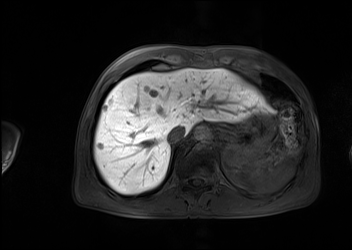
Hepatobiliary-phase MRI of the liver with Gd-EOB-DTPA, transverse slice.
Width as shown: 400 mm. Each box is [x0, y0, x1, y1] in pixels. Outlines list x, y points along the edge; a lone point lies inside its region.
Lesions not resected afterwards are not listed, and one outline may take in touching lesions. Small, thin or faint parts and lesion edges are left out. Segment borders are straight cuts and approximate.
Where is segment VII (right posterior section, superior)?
Outline 166,137 170,149 167,168 160,182 149,189 136,193 122,193 116,190 105,179 96,162 96,159.
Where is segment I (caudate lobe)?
Outline 187,113 192,113 197,118 198,121 192,126 186,135 184,136 185,128 178,124 178,120 180,117.
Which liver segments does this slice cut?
Segments I, II, IV, VII and VIII.
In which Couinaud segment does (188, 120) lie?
Segment I (caudate lobe).
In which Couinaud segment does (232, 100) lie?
Segment II (left lateral section, superior).